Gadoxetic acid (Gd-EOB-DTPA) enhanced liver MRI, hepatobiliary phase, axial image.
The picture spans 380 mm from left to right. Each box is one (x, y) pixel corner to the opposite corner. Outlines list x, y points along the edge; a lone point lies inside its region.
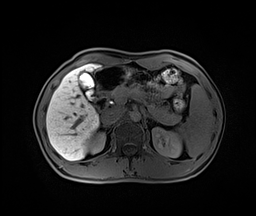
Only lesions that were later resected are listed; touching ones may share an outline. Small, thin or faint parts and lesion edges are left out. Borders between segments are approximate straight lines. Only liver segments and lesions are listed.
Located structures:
- Segment IV: outline 88,64 93,64 94,65 97,65 98,66 95,68 94,68 90,71 86,70 85,69 82,69 78,72 75,71 76,69 77,69 80,67 82,67 85,65 87,65
- Segment V: outline 74,70 77,73 77,84 80,91 85,99 93,107 96,114 47,115 48,107 54,92 60,85 63,78 68,73
- Segment VI: outline 96,115 97,115 98,118 98,124 85,141 85,151 83,157 79,159 70,160 65,158 54,148 50,142 47,131 47,116